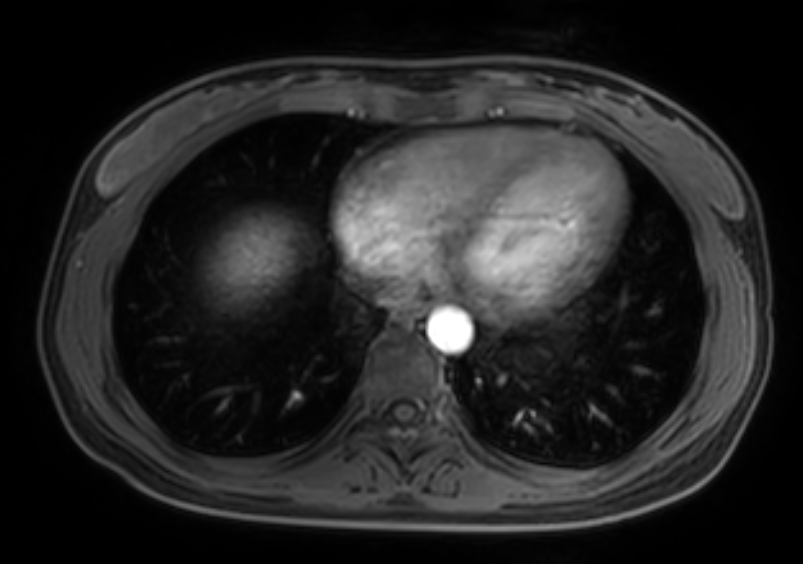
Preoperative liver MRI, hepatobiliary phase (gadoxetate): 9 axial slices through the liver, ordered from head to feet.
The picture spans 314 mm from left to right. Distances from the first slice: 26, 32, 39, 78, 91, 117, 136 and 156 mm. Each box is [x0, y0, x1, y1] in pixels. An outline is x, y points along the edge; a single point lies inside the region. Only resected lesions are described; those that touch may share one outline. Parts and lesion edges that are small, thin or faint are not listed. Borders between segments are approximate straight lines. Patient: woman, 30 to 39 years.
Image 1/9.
Cuts segment VIII.
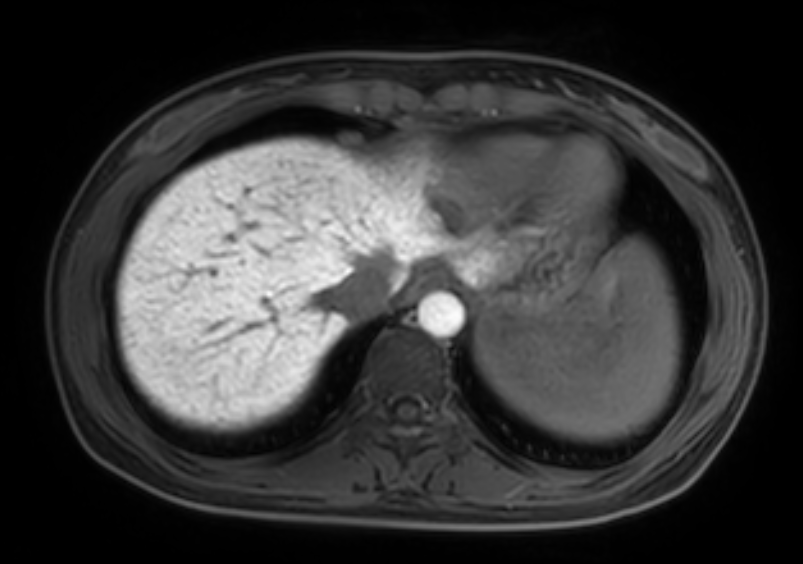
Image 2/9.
Cuts segments II, IV, VII and VIII. Liver lesion at [425, 164, 487, 236], in segment II, measuring 30 mm on this slice, darker than the surrounding parenchyma.
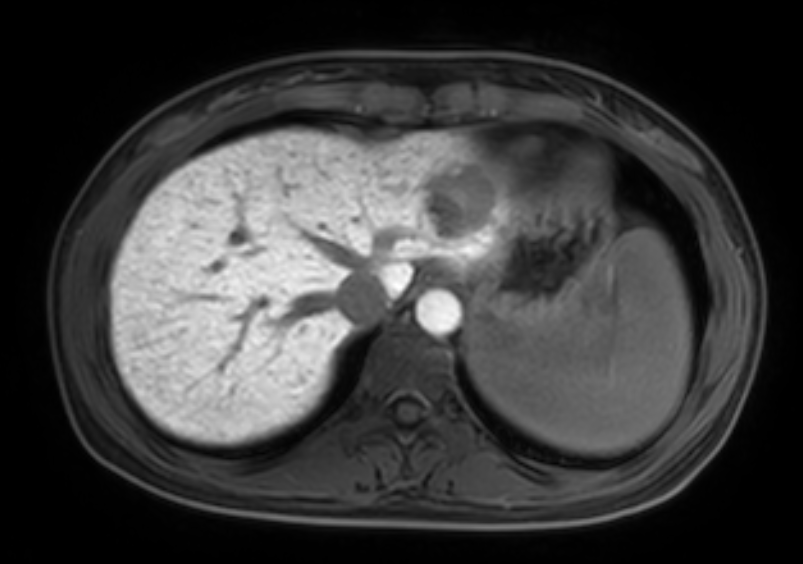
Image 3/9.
Cuts segments I, II, IV, VII and VIII. Liver lesion at [423, 160, 500, 239], located in segment II, measuring 32 mm on this slice, darker than the surrounding parenchyma.
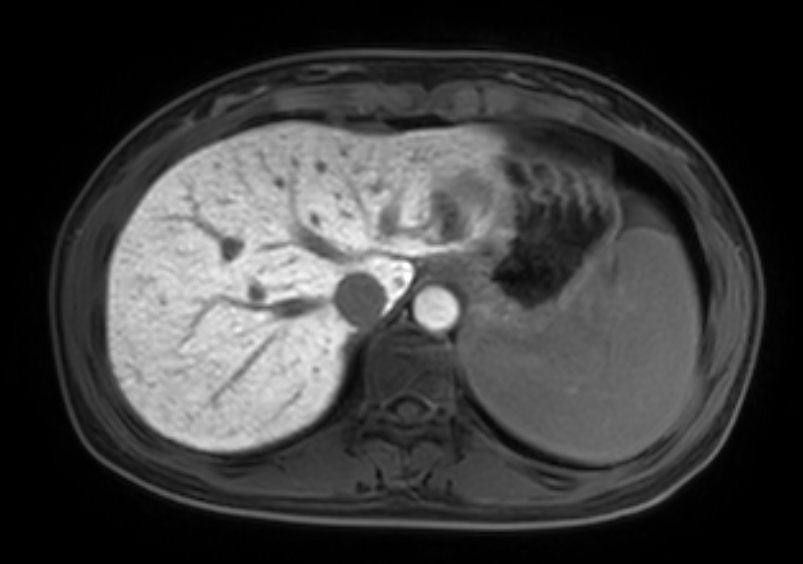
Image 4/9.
Cuts segments I, II, IV, VII and VIII. Liver lesion at [429, 169, 496, 243], in segment II, 31 mm across on this slice, hypointense to the surrounding liver.
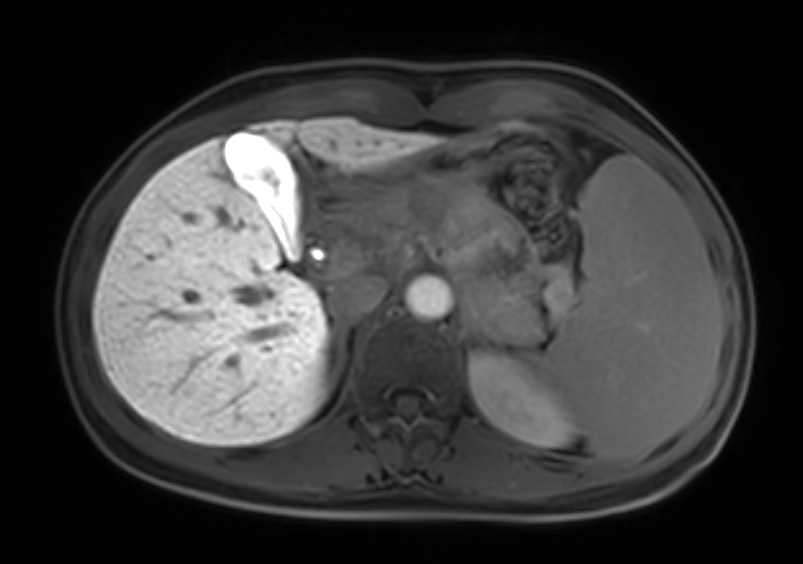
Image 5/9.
Cuts segments III, V and VI.
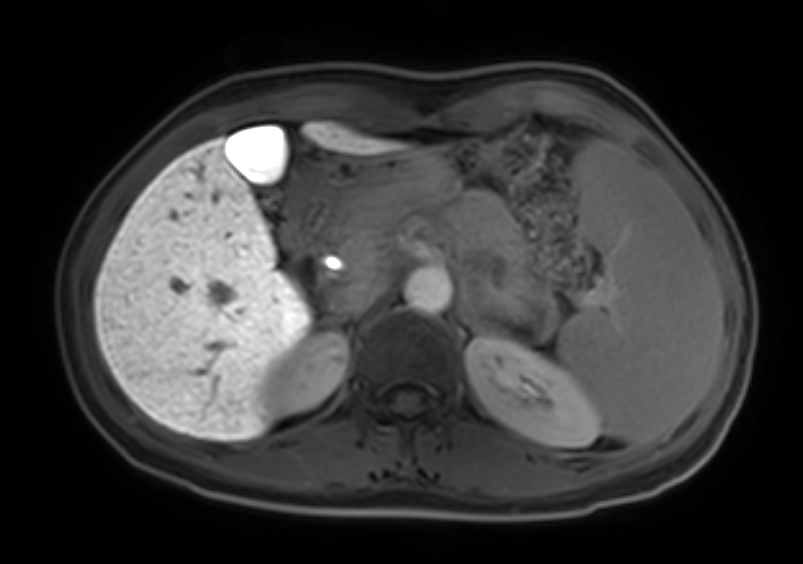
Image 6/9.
Cuts segments III, V and VI.
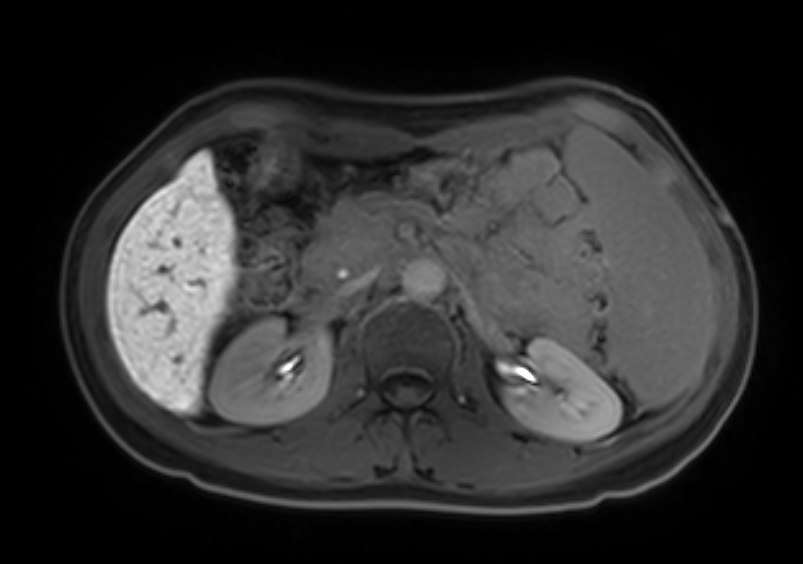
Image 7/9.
Cuts segments V and VI.
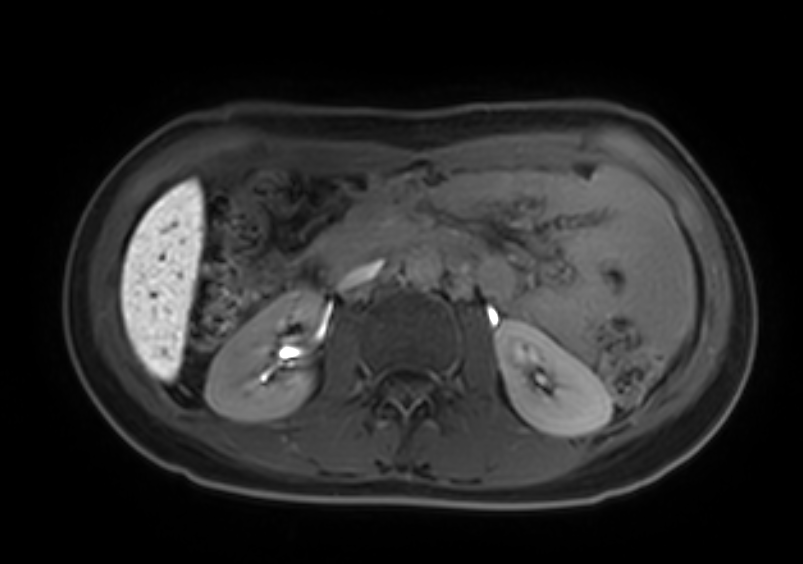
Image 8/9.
Cuts the liver.
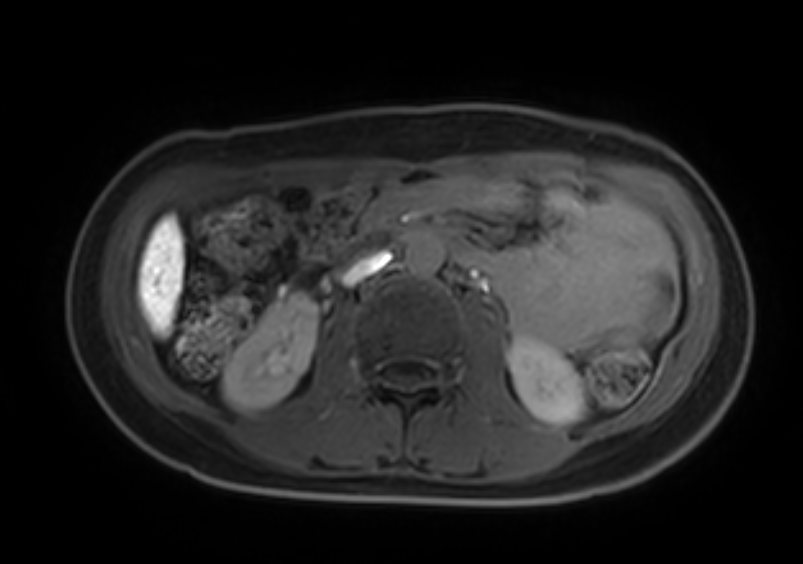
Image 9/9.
Cuts the liver.
Overall: liver lesion in segment II, up to 32 mm across; later resected. Histology of the resected specimen: hepatocellular carcinoma. Non-tumoral liver on pathology: fibrosis or cirrhosis.